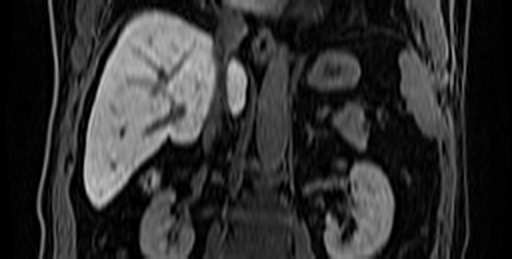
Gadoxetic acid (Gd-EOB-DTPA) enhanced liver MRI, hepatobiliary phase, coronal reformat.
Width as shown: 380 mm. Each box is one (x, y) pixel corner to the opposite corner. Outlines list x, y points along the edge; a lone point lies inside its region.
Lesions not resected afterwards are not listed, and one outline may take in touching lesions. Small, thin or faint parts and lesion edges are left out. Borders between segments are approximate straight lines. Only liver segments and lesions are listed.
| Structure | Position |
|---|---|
| segment 1 | outline 232,57 237,57 239,63 243,65 243,71 247,78 245,108 241,112 230,112 228,98 224,91 228,87 224,75 226,65 |
| segment 5 | outline 92,113 166,113 166,121 183,121 183,113 204,113 205,120 197,130 199,136 190,145 181,145 169,137 160,141 155,152 131,171 113,201 96,209 86,193 82,172 86,126 |
| segment 8 | outline 143,8 166,8 184,24 211,37 219,59 213,104 206,113 184,112 184,104 171,104 168,113 92,112 106,61 112,59 128,21 |
This slice passes through no resected lesion.